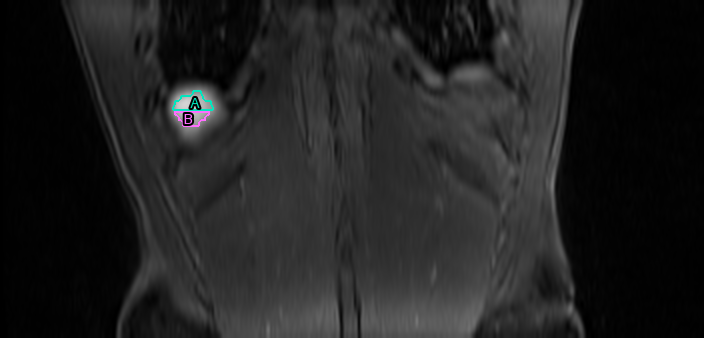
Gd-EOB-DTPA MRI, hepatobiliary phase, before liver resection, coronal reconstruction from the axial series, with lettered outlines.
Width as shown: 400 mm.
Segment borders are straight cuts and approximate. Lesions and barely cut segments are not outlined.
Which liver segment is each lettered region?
A: segment VII
B: segment VI